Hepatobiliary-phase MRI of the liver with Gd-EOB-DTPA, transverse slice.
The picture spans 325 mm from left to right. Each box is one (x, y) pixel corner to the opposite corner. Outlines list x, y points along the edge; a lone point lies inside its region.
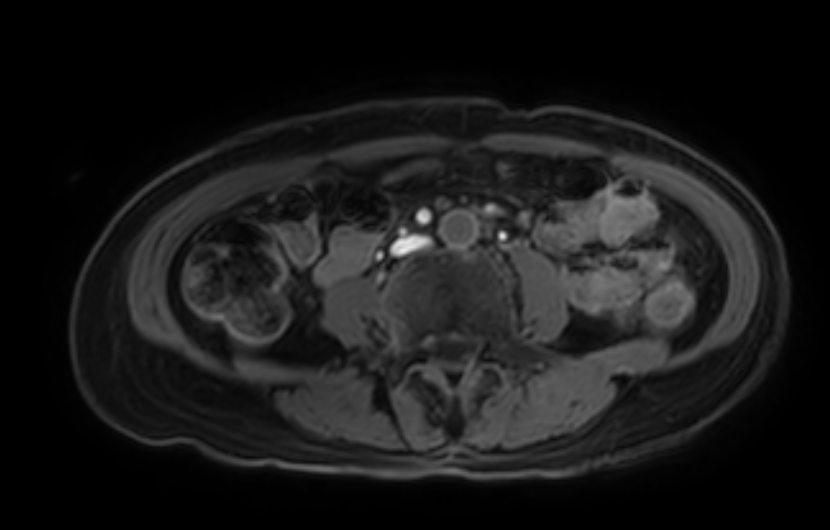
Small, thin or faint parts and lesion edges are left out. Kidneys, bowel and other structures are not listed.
Back muscle group (paraspinal): outline 352,369 358,372 356,379 372,378 368,412 391,423 403,444 400,450 321,437 283,415 274,401 277,394 307,391 and outline 399,388 418,405 421,412 421,419 416,429 416,451 413,449 405,435 402,426 399,423 400,421 396,403 391,394 393,390 396,392 and box (464, 366) to (617, 448).